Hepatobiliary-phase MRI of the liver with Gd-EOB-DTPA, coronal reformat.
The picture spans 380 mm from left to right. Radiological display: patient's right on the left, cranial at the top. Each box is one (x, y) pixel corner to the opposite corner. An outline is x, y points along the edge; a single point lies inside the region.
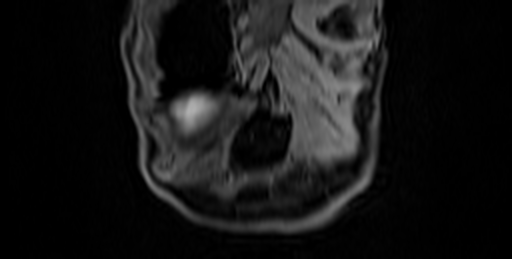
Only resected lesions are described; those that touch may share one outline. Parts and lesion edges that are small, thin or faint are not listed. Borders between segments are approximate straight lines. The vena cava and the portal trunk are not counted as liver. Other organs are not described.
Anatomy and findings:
- Liver: outline 191,97 204,97 211,108 207,116 197,124 184,124 178,110
This slice passes through no resected lesion.